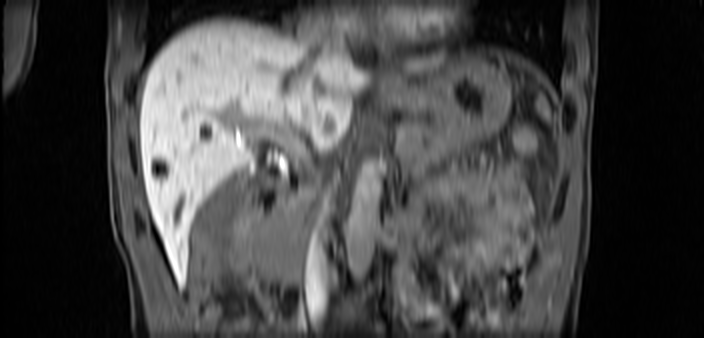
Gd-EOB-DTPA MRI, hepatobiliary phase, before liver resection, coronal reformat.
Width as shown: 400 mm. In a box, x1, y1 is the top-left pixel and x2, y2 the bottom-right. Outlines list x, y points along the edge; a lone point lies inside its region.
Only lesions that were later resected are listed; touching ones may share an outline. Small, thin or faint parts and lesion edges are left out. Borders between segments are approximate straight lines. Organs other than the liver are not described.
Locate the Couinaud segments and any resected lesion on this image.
Segment I (caudate lobe): outline 316,84 321,90 342,90 345,95 351,95 353,101 351,125 343,141 330,152 321,152 310,133 292,120 292,112. Segment II (left lateral section, superior) occupies outline 327,53 344,58 347,63 352,63 355,69 360,69 367,75 367,83 360,94 345,94 342,89 320,88 316,83 318,64. Segment IV (left medial section) occupies outline 288,37 291,42 301,43 305,48 305,67 317,69 317,72 315,88 307,91 291,115 280,115 282,101 278,96 292,72. Segment V (right anterior section, inferior): outline 143,116 277,117 239,128 251,143 247,151 253,154 253,162 243,163 238,173 229,173 213,194 199,202 187,233 185,289 178,289 146,199 140,146. Segment VIII (right anterior section, superior) lies at outline 211,16 242,16 245,21 258,21 265,32 287,37 291,72 277,96 281,101 279,115 141,116 142,96 154,59 179,32 193,26 195,21 208,21.
This slice passes through no resected lesion.